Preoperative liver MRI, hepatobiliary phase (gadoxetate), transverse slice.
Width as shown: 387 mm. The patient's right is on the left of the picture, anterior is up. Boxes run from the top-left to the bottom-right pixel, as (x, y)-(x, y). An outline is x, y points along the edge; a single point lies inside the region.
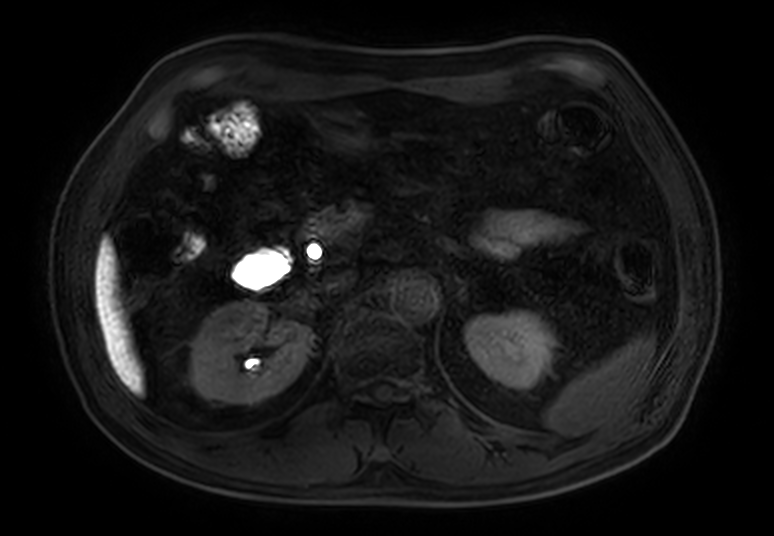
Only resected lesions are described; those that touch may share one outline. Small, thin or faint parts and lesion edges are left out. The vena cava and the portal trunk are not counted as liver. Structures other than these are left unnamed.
{"liver": "outline (104, 244) (111, 246) (111, 259) (113, 260) (111, 291) (109, 292) (111, 313) (115, 314) (119, 322) (121, 335) (125, 342) (125, 351) (137, 376) (137, 387) (133, 391) (122, 383) (120, 376) (116, 373) (106, 343) (106, 336) (102, 331) (100, 296) (96, 285) (96, 264) (100, 259)", "spleen": "outline (642, 336) (653, 342) (649, 369) (613, 417) (583, 431) (560, 431) (548, 425) (548, 406) (558, 399) (560, 390) (572, 378) (581, 378) (584, 372) (593, 370) (602, 360)", "right paraspinal muscle group (erector spinae)": "(214, 402)-(373, 479)", "left paraspinal muscle group (erector spinae)": "outline (420, 400) (443, 402) (494, 452) (537, 450) (543, 454) (545, 463) (529, 473) (516, 473) (505, 479) (458, 481) (418, 471) (394, 453) (388, 436) (394, 420) (409, 420)"}